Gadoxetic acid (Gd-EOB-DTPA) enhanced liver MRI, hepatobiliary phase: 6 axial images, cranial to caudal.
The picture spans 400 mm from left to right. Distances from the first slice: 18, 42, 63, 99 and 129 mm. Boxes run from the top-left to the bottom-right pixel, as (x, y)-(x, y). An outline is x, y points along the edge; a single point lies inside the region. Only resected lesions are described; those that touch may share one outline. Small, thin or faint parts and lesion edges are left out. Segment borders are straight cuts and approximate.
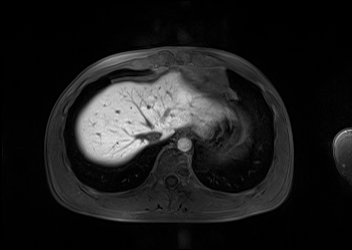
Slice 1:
Cuts segments 1, 2, 4, 7 and 8.
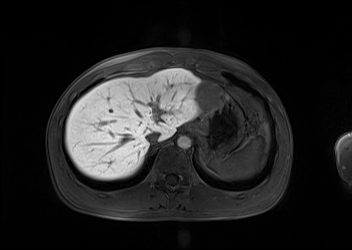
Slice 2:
Cuts segments 1, 2, 4, 7 and 8. Lesion at (194, 80)-(223, 111), lying in segment 2, measuring 37 mm on this slice, hypointense to the surrounding liver.
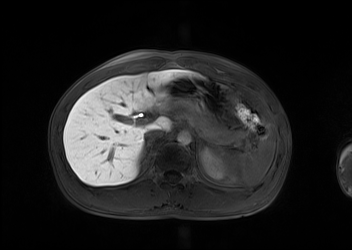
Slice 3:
Cuts segments 1, 3, 4, 7 and 8.
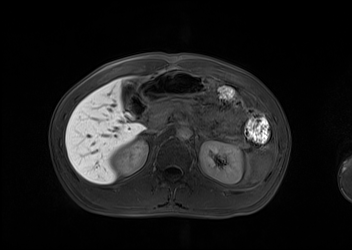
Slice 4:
Cuts segments 4, 5 and 6.
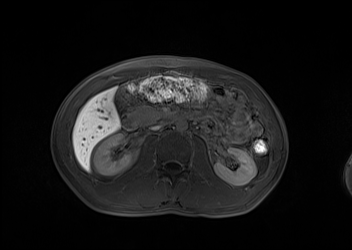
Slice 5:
Cuts segments 4, 5 and 6.
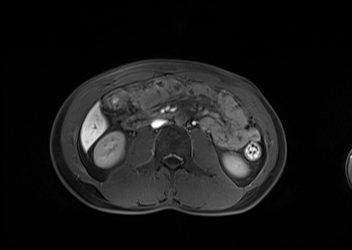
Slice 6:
Cuts the liver.
Impression: lesion in segment 2 with extension into segment 3, up to 37 mm across; later resected. Pathology result on record: hepatocellular carcinoma.